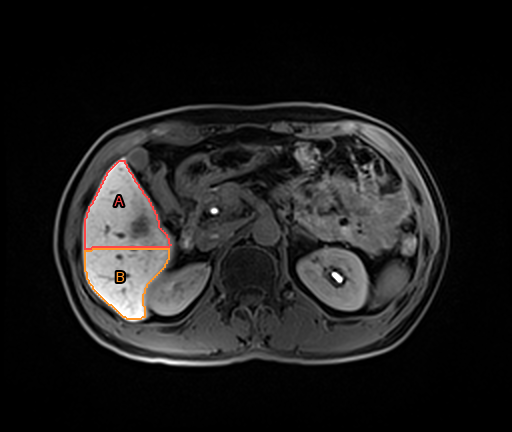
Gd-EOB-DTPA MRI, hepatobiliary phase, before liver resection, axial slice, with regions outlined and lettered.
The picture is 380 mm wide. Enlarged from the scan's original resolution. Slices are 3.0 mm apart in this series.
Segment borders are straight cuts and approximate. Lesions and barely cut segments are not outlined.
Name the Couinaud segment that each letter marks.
A: Couinaud segment V
B: Couinaud segment VI